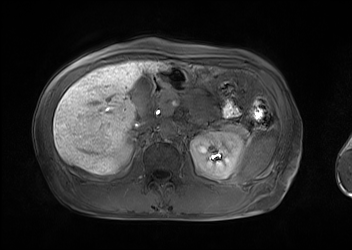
Gadoxetic acid (Gd-EOB-DTPA) enhanced liver MRI, hepatobiliary phase, axial slice.
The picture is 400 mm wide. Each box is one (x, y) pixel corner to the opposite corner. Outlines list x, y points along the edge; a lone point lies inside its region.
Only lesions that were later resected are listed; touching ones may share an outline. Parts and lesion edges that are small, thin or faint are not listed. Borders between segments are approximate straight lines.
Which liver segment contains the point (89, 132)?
S6.
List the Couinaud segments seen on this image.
S4, S5 and S6.
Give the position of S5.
Outline 125,62 130,62 141,74 126,92 134,106 134,114 126,113 75,83 83,76 98,68.
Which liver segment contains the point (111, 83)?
S5.